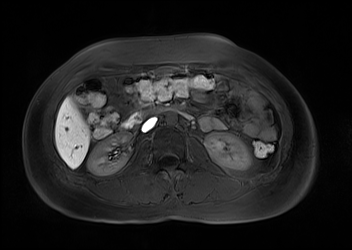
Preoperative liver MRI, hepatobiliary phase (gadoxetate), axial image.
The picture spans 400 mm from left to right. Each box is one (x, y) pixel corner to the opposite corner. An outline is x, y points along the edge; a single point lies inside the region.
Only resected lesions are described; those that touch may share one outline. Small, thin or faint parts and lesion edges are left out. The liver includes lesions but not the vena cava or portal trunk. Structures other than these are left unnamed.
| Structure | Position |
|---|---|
| liver | outline 67,96 72,102 87,130 87,149 83,159 75,167 71,167 62,157 58,151 55,137 56,121 59,110 |
| right paraspinal musculature | (137, 189) |
| left paraspinal musculature | (201, 186) |
This slice passes through no resected lesion.